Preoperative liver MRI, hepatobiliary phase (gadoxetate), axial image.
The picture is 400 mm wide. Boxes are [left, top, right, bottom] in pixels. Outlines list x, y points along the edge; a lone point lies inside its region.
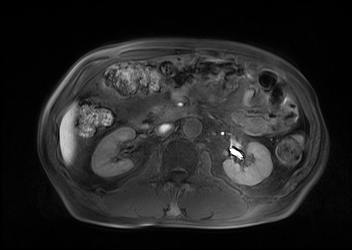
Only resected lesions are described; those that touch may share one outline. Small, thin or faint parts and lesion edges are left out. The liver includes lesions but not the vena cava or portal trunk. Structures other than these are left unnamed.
{"liver": "outline 70,108 72,109 72,157 70,162 67,162 61,153 60,124 64,115", "right paraspinal muscle group": "(146, 200)", "left paraspinal muscle group": "outline 202,188 216,188 242,198 247,205 245,211 239,217 234,218 215,219 214,212 208,215 207,217 191,217 188,214 187,209 183,207 181,192 186,190 193,191"}